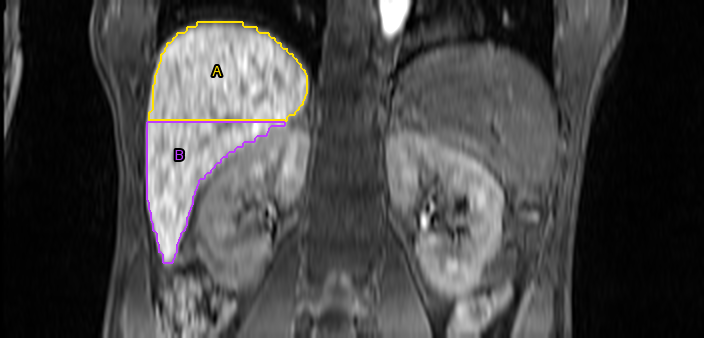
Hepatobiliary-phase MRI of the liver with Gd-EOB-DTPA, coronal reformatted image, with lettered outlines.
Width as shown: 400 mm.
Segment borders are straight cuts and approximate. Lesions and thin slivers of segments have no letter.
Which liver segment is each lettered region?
A: segment VII (right posterior section, superior)
B: segment VI (right posterior section, inferior)